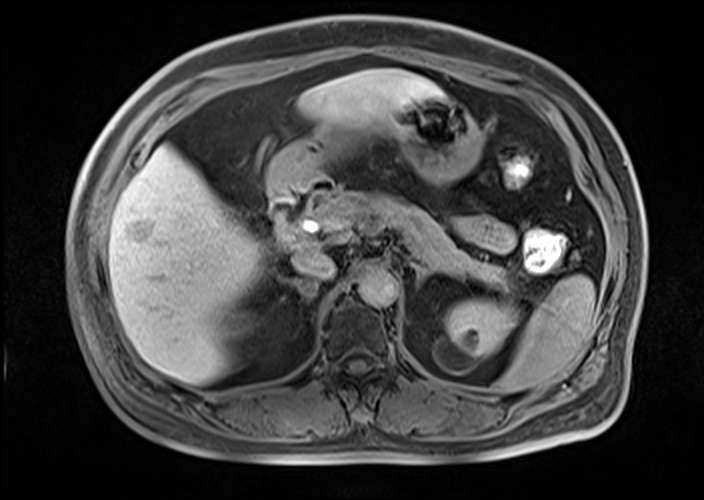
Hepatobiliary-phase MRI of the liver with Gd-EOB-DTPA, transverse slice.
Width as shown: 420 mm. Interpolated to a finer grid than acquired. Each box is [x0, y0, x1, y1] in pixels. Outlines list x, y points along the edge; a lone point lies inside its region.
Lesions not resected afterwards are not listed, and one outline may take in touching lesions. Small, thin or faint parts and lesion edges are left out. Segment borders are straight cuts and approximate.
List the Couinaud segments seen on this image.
Segments III, V and VI.
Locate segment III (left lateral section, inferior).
Outline 370,68 399,68 423,76 445,92 445,101 426,99 393,117 386,117 373,129 340,129 324,125 294,107 300,94 306,90.
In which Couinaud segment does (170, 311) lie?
Segment VI (right posterior section, inferior).
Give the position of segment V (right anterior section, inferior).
Outline 160,146 169,146 189,162 215,196 227,219 255,248 257,257 110,265 110,226 116,206 132,178.